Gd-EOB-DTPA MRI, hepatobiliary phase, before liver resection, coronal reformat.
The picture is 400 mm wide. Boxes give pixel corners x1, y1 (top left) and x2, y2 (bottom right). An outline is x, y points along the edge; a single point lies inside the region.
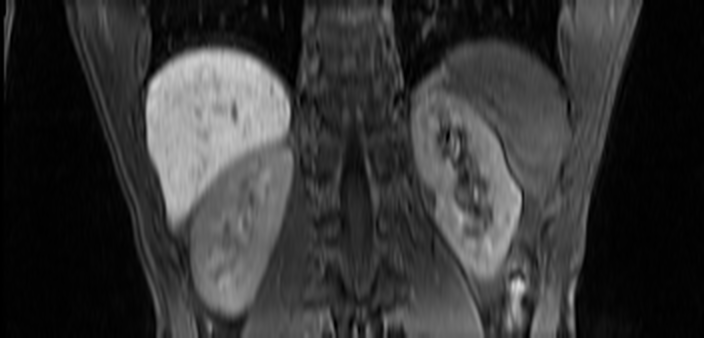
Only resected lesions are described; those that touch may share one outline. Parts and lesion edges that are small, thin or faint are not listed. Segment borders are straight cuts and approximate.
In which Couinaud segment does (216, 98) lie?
Segment VII (right posterior section, superior).
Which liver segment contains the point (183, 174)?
Segment VI (right posterior section, inferior).
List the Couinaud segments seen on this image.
Segments VI and VII.